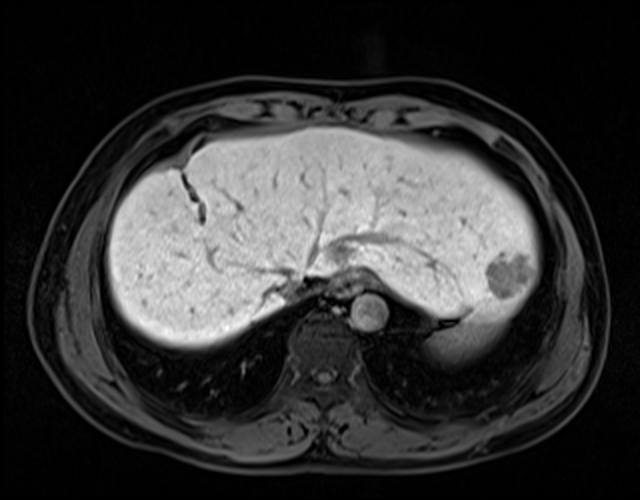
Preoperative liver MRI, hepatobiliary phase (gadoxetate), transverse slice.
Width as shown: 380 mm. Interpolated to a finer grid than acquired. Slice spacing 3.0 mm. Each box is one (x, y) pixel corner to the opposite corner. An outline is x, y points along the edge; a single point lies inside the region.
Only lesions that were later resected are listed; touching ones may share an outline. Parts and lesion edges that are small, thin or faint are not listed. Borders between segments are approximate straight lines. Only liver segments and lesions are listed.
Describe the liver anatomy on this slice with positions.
Couinaud segment II is seen at (442, 231). Couinaud segment IV lies at (268, 189). Couinaud segment VII lies at (180, 306). Couinaud segment VIII lies at (163, 222). The lesion occupies (484, 250) to (535, 299), located in Couinaud segment II, measuring 33 mm on this slice, darker than the surrounding parenchyma.